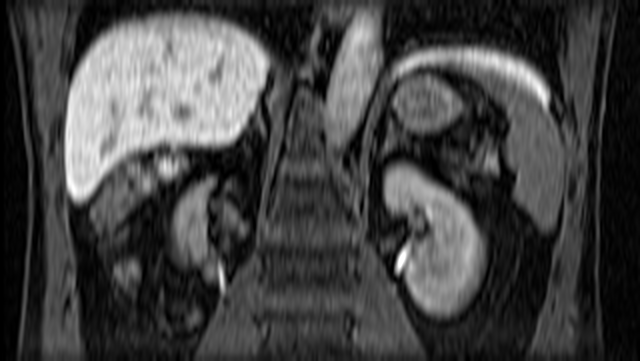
Liver MRI in the hepatobiliary phase after gadoxetic acid, coronal reconstruction from the axial series.
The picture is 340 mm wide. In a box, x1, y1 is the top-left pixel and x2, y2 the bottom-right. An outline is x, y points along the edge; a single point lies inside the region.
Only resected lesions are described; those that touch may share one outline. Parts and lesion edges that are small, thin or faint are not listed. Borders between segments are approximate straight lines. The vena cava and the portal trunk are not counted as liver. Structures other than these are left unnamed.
The liver is seen at outline 153,11 200,11 203,17 232,23 255,40 263,52 265,66 251,111 235,139 227,140 224,146 171,146 165,140 162,146 139,146 136,151 127,151 105,170 89,195 77,202 66,179 66,119 70,91 80,63 90,46 115,23 130,23 133,17 150,17 and outline 445,45 482,45 485,51 500,51 503,56 514,56 517,62 522,62 525,68 535,74 543,94 539,95 534,86 525,84 522,78 511,78 508,72 491,72 488,67 467,67 464,61 421,61 418,67 402,66 409,56 418,56 421,51 442,51. The spleen lies at outline 471,73 514,73 517,88 534,96 555,125 563,179 552,230 539,230 534,215 518,201 516,165 510,162 508,150 508,108 496,100 494,89 480,78 471,78.